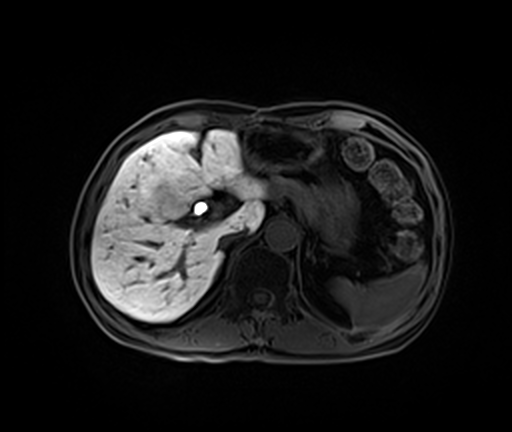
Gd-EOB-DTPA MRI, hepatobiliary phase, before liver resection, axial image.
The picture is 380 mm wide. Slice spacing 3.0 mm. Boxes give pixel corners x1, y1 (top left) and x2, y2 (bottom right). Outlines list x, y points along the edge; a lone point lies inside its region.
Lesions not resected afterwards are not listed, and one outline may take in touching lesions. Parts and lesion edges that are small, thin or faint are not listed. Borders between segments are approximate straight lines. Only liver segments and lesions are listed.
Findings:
- Segment I: x1=220 y1=200 x2=263 y2=233
- Segment III: x1=202 y1=130 x2=263 y2=201
- Segment IV: outline 170,132 191,132 197,136 197,141 189,153 198,164 203,164 205,175 211,184 207,195 186,201 122,169 124,160 132,152 150,140
- Segment V: outline 120,168 189,202 187,211 173,220 178,228 199,234 219,226 223,235 220,235 217,241 92,251 98,214
- Segment VI: x1=92 y1=242 x2=221 y2=321
No lesion that was later resected is cut by this slice.